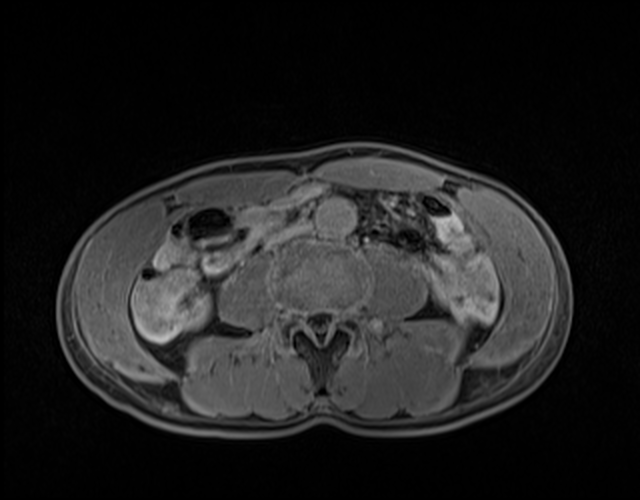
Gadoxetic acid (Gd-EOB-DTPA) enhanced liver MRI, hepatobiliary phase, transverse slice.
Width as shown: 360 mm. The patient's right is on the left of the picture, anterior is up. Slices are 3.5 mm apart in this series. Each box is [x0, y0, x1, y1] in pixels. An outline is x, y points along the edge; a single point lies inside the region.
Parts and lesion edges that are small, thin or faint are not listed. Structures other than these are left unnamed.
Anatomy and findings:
- Right back muscle group (paraspinal): outline 280,352 291,352 291,357 303,362 307,368 311,399 301,409 279,417 264,417 257,413 206,413 188,403 184,386 194,378 209,374 216,360 225,358 228,366 265,360 273,366
- Left back muscle group (paraspinal): outline 394,338 415,342 436,356 443,356 453,370 451,395 441,405 427,411 362,411 338,403 336,396 340,390 336,387 336,376 346,354 350,350 367,354 372,346 391,354 388,342